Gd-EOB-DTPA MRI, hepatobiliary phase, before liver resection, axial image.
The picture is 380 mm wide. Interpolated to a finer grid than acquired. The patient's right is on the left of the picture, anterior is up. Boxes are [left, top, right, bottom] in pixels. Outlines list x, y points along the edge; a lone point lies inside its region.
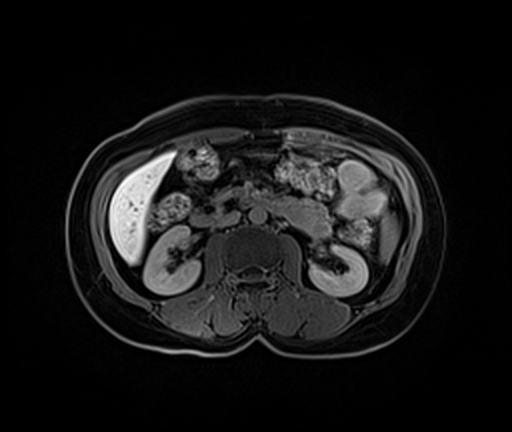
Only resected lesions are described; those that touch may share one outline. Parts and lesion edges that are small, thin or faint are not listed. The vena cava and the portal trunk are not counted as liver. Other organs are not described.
The liver occupies outline 164,154 171,154 173,157 149,198 143,214 141,253 137,261 130,263 122,257 112,239 110,204 118,186 132,172. The spleen lies at outline 390,214 395,216 395,229 397,230 397,233 395,234 395,243 391,248 391,253 387,259 384,259 382,257 382,234 384,233 386,218. The right back muscle group (paraspinal) lies at outline 214,292 227,292 232,310 238,296 249,298 251,313 249,319 239,322 241,331 192,333 164,317 166,304 197,300. The left back muscle group (paraspinal) lies at outline 284,292 291,292 320,306 345,306 349,308 349,319 345,325 329,335 308,337 304,333 304,328 310,320 306,317 289,335 280,335 270,329 262,317 260,306 264,296 279,296.